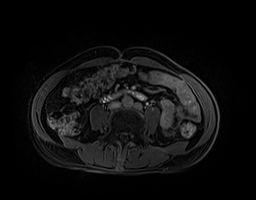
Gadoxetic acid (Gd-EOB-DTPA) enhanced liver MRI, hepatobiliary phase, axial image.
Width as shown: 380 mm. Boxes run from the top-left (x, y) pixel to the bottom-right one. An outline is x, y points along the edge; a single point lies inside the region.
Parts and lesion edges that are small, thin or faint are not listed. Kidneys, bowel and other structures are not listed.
Right paraspinal muscle group: (79, 142) to (115, 165). Left paraspinal muscle group: (126, 146) to (168, 167).